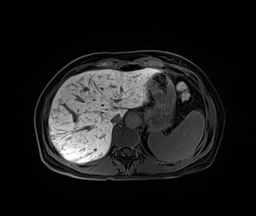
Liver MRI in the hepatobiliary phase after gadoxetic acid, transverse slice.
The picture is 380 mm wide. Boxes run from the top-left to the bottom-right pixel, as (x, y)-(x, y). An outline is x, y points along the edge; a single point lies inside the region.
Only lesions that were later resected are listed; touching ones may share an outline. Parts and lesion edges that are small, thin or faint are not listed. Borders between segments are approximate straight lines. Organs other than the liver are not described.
Segment I occupies outline (113, 108) (124, 108) (126, 109) (126, 111) (122, 116) (121, 116) (119, 114) (112, 115) (111, 110). Segment II is seen at outline (145, 68) (151, 68) (157, 70) (157, 71) (146, 82) (146, 99) (140, 105) (134, 107) (112, 108) (96, 70) (110, 69) (127, 72). Segment IV is seen at outline (93, 70) (95, 70) (106, 97) (110, 104) (110, 112) (58, 91) (62, 84) (70, 77) (86, 71). Segment VII is seen at outline (110, 122) (112, 124) (110, 143) (106, 152) (98, 158) (91, 159) (84, 162) (77, 162) (67, 159) (62, 155) (52, 141) (52, 136) (54, 135) (59, 135) (67, 132). Segment VIII: outline (57, 92) (94, 106) (101, 110) (106, 111) (113, 116) (109, 122) (52, 135) (50, 133) (49, 116) (51, 111) (52, 102).